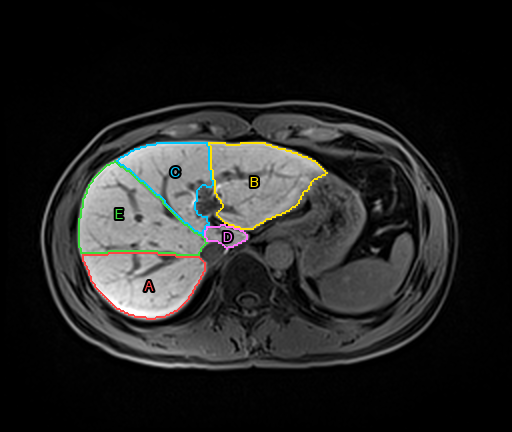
Liver MRI in the hepatobiliary phase after gadoxetic acid, axial image, with regions outlined and lettered.
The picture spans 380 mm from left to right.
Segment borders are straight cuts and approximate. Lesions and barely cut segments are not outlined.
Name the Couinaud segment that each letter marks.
A: Couinaud segment VII
B: Couinaud segment III
C: Couinaud segment IV
D: Couinaud segment I
E: Couinaud segment VIII